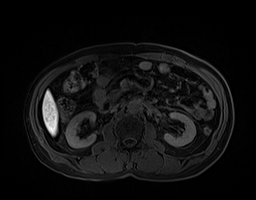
Hepatobiliary-phase MRI of the liver with Gd-EOB-DTPA, axial slice.
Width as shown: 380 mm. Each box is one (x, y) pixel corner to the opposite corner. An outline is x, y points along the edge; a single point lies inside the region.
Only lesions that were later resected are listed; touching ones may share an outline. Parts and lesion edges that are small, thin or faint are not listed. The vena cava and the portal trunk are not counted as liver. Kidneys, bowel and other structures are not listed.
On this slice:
- Liver: (43, 91) to (57, 135)
- Right paraspinal musculature: (81, 150) to (126, 173)
- Left paraspinal musculature: (133, 149) to (179, 173)
No resected lesion lies on this slice.